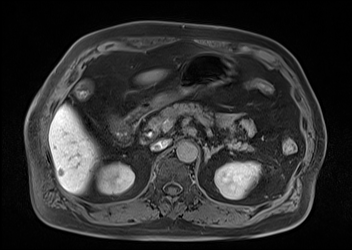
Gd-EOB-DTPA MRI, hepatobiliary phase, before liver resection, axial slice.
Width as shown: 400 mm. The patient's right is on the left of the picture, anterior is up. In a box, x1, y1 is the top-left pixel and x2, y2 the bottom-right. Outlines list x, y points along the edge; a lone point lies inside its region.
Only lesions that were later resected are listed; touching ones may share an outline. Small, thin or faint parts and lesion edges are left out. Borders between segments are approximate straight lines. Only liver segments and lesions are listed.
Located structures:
- S5: (67, 132)
- S6: (73, 169)